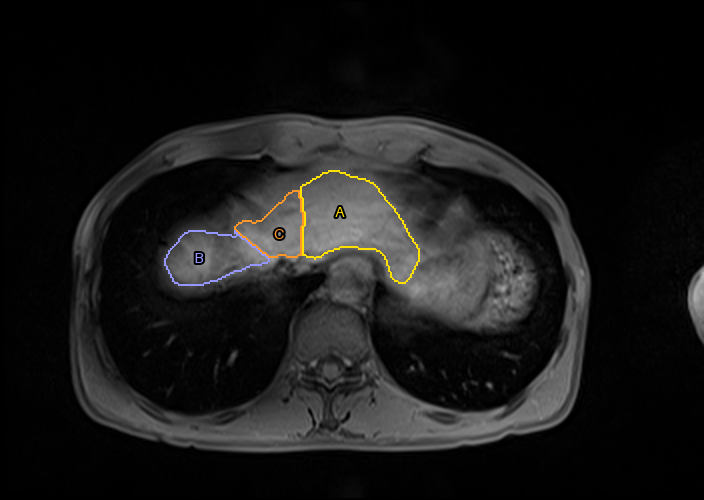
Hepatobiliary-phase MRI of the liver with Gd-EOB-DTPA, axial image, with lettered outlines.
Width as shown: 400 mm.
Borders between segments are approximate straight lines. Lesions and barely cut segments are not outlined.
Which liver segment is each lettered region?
A: S2
B: S8
C: S4